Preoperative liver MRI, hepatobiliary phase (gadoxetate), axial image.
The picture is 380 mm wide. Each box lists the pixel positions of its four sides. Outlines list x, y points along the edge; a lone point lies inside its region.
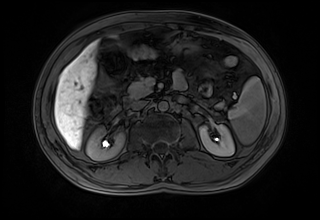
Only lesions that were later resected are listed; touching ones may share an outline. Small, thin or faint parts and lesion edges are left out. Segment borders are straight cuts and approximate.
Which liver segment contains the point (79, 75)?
Couinaud segment V.
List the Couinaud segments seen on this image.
Couinaud segments V and VI.
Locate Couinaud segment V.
Outline (94, 42) (95, 42) (93, 50) (95, 74) (91, 82) (89, 92) (58, 88) (63, 71) (86, 47).